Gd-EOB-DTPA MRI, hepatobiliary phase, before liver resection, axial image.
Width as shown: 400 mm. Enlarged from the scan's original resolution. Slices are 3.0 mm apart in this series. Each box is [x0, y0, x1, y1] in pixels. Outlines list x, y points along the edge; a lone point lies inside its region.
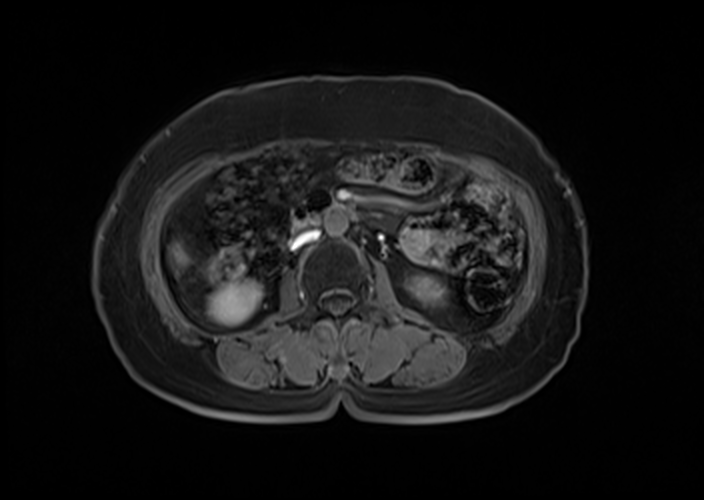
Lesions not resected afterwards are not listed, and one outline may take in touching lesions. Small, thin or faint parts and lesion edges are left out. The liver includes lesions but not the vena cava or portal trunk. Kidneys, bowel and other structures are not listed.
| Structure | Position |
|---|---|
| right paraspinal musculature | outline 282,326 302,334 322,330 329,334 331,349 325,354 325,361 317,370 313,383 300,383 277,359 273,363 279,370 279,381 269,387 240,383 222,367 218,355 222,344 263,336 |
| left paraspinal musculature | outline 396,324 429,330 427,341 432,346 438,340 455,342 463,356 459,369 447,379 427,385 398,383 399,371 379,381 368,381 354,361 350,334 364,326 389,330 |
No lesion that was later resected is cut by this slice.